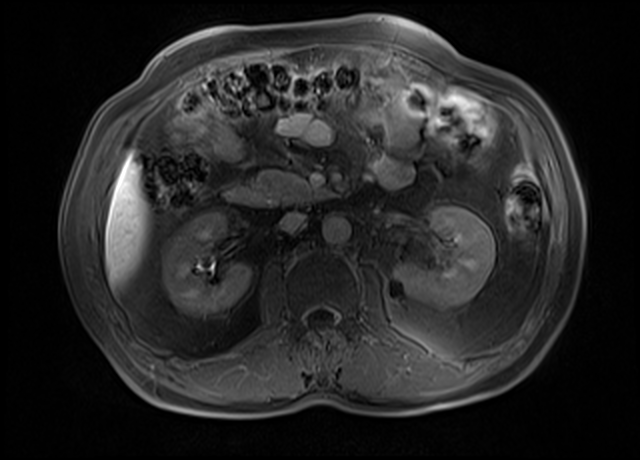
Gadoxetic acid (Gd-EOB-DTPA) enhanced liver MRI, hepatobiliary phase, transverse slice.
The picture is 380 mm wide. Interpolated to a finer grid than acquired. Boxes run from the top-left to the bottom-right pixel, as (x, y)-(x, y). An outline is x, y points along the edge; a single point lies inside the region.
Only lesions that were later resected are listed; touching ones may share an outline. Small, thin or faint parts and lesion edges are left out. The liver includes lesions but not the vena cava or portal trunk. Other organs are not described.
Liver: (106, 154)-(143, 285). The right paraspinal muscle group (erector spinae) occupies (186, 346)-(313, 399). The left paraspinal muscle group (erector spinae) lies at (328, 342)-(459, 397).